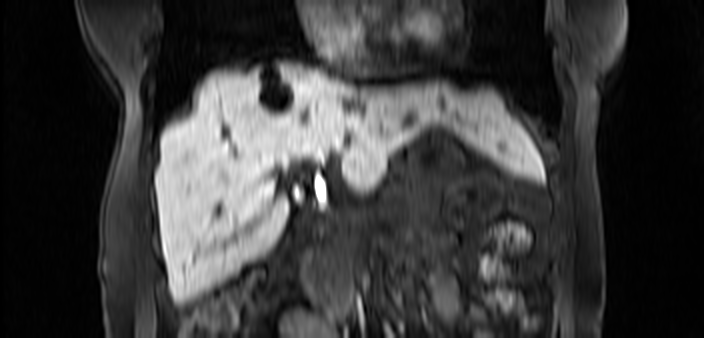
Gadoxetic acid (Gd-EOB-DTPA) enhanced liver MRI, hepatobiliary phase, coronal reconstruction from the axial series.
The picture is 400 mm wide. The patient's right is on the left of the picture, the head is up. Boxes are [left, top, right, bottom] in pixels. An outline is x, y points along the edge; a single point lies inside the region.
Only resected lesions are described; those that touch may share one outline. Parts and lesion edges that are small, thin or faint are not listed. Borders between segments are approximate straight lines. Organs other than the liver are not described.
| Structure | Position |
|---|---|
| Couinaud segment I | outline 350,143 365,143 369,153 387,164 381,183 374,189 353,189 342,178 342,154 338,148 348,148 |
| Couinaud segment II | outline 344,85 380,90 383,95 400,85 449,85 461,95 465,90 492,90 531,141 465,142 446,126 431,126 428,131 419,131 412,142 349,142 354,128 348,120 |
| Couinaud segment III | outline 366,143 405,143 405,146 404,147 399,147 396,152 393,152 391,154 389,162 385,163 384,159 382,157 376,157 376,154 374,152 369,152 368,151 and outline 531,142 535,143 539,157 543,159 546,184 519,179 516,173 497,168 490,157 484,157 472,146 472,143 |
| Couinaud segment IV | outline 315,74 343,85 347,120 353,128 352,136 341,138 340,147 327,149 327,157 306,157 306,112 |
| Couinaud segment V | outline 173,179 273,180 275,194 287,202 287,215 271,252 243,263 182,305 168,294 158,241 |
| Couinaud segment VI | outline 152,180 171,180 171,183 169,186 171,191 171,194 169,196 169,204 167,209 163,212 163,215 161,217 159,226 156,220 156,207 154,204 154,186 152,183 |
| Couinaud segment VII | outline 158,137 163,138 171,153 177,154 172,179 152,179 158,162 |
| Couinaud segment VIII | outline 257,63 300,63 303,69 319,70 307,96 305,167 275,168 266,179 175,179 178,154 158,136 164,122 186,114 194,104 190,96 196,85 202,85 209,74 219,69 254,69 |
No lesion that was later resected is cut by this slice.